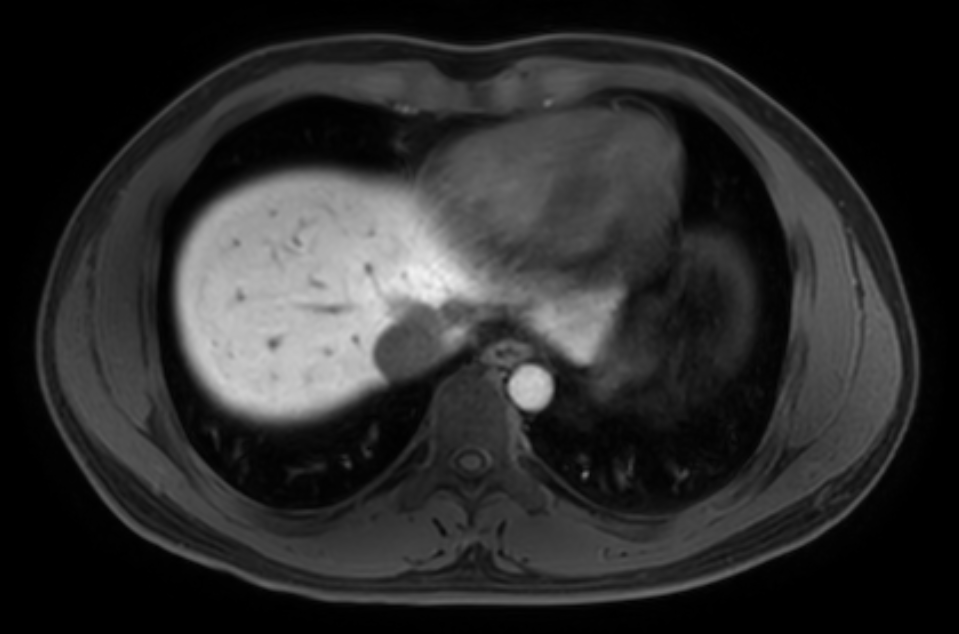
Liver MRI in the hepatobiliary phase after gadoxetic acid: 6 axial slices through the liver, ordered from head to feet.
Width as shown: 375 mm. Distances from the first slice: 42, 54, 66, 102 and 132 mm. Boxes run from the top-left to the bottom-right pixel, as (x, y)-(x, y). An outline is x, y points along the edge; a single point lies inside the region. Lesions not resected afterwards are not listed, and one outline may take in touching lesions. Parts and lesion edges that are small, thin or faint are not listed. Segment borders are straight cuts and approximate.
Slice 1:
Seen here: segments II, IV, VII and VIII.
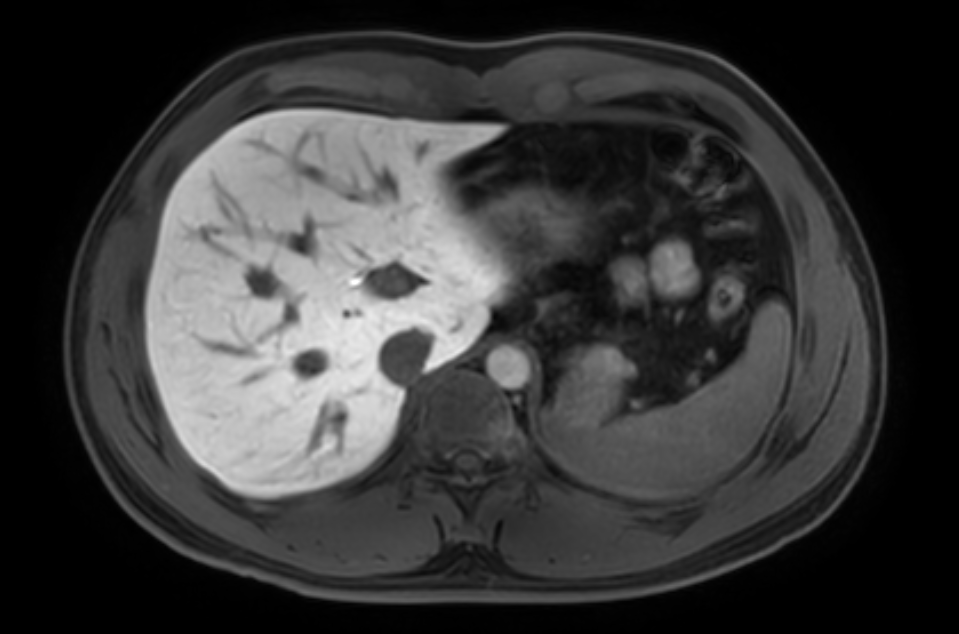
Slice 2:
Seen here: segments I, III, IV, VII and VIII.
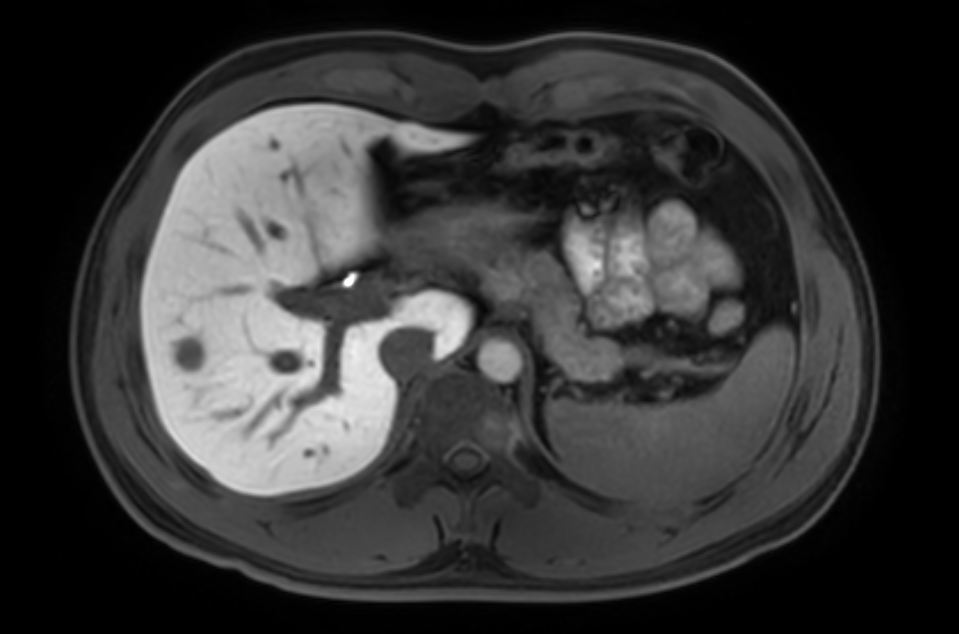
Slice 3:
Seen here: segments I, III, IV, V and VI. Hepatic lesion at (173, 338)-(204, 373), in segment V, partly also segment VI, 15 mm across on this slice, hypointense relative to the liver.
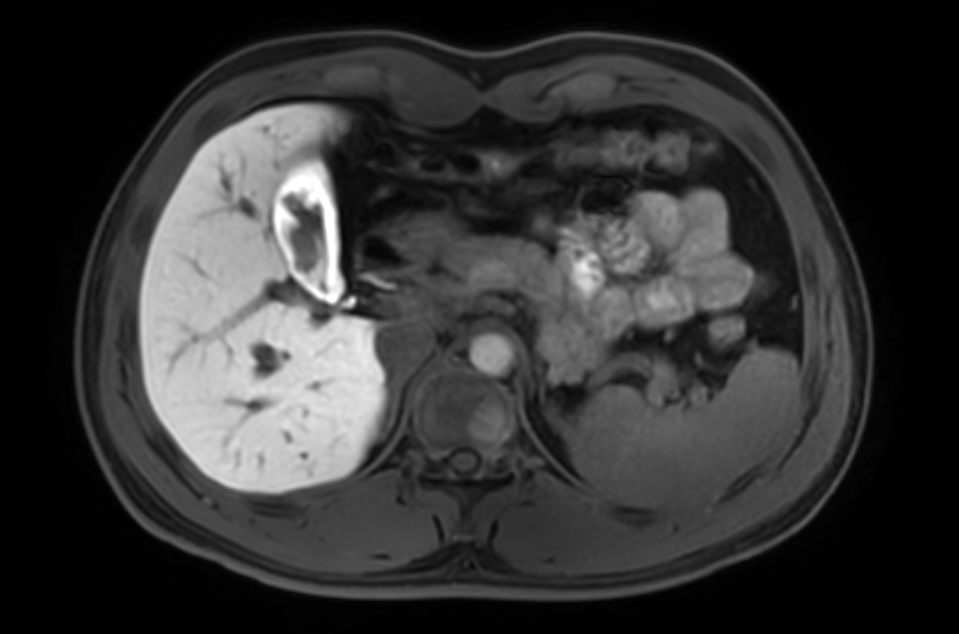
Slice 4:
Seen here: segments IV, V and VI.
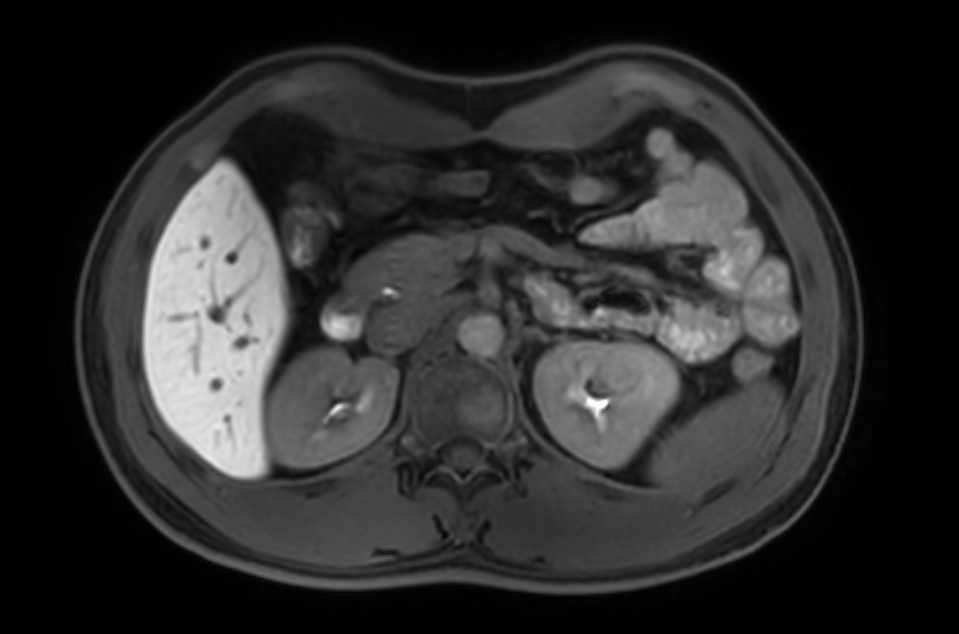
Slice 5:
Seen here: segments V and VI.
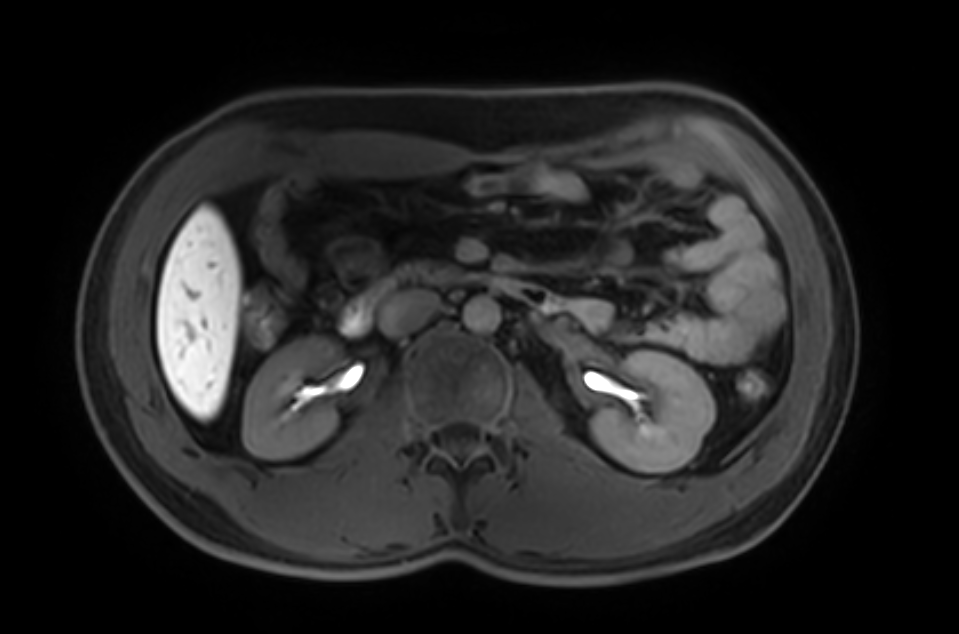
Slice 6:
Seen here: the liver.
Summary: hepatic lesion in segment V, extending into segment VI, up to 15 mm across; later resected. Histology of the resected specimen: inflammatory follicular dendritic cell sarcoma.